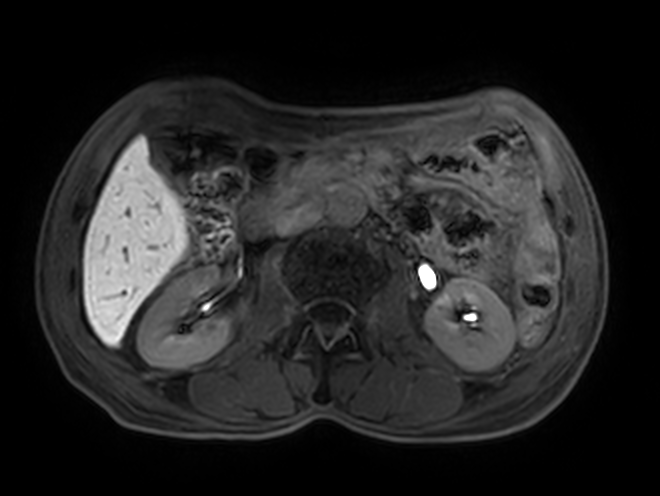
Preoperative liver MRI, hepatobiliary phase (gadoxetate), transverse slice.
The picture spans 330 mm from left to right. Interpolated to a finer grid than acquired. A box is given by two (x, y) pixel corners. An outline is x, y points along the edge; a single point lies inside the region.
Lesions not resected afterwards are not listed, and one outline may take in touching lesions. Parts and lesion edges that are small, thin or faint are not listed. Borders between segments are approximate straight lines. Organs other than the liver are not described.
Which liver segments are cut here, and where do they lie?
Couinaud segment V is seen at outline (138, 138) (145, 140) (149, 165) (179, 204) (185, 243) (175, 261) (84, 263) (88, 230) (104, 188) (122, 154). Couinaud segment VI: outline (122, 262) (173, 263) (141, 300) (131, 314) (123, 335) (112, 345) (98, 335) (88, 317) (84, 299) (84, 264).
No resected lesion lies on this slice.